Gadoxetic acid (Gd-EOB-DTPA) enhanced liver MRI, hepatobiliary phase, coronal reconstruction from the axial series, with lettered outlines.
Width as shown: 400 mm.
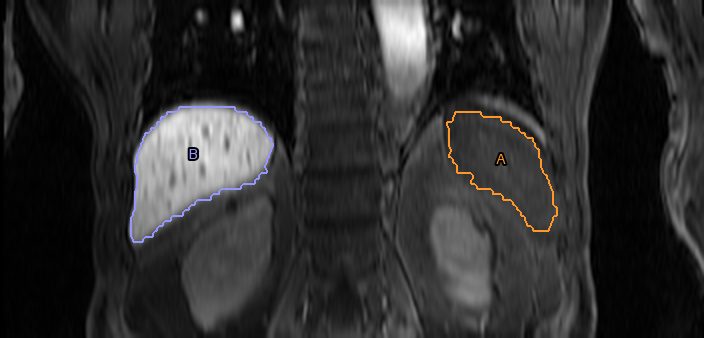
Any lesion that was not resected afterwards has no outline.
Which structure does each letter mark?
A: spleen
B: liver